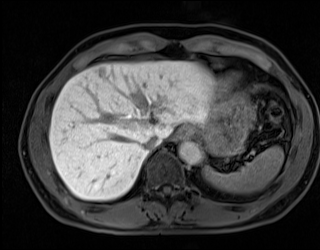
Hepatobiliary-phase MRI of the liver with Gd-EOB-DTPA, axial slice.
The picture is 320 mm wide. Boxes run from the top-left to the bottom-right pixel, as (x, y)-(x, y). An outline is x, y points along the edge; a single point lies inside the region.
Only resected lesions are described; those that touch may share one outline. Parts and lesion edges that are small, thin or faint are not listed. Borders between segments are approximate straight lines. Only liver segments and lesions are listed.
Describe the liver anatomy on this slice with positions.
S1 is seen at outline (158, 122) (169, 122) (172, 125) (173, 130) (158, 144) (157, 144) (156, 143) (157, 138) (155, 136) (149, 136) (146, 128) (150, 123) (157, 123). S2 occupies outline (161, 60) (181, 60) (200, 63) (208, 68) (213, 76) (214, 82) (213, 92) (207, 103) (205, 121) (203, 123) (180, 122) (172, 124) (169, 121) (158, 121) (149, 116) (145, 63) (147, 61). S4 lies at outline (111, 62) (145, 62) (146, 100) (148, 104) (147, 119) (150, 122) (145, 129) (76, 76) (88, 68). S7: outline (49, 137) (140, 143) (142, 148) (148, 153) (141, 163) (131, 186) (120, 198) (108, 202) (86, 200) (73, 195) (58, 175) (49, 151). S8 occupies outline (73, 74) (115, 106) (120, 112) (143, 128) (149, 138) (145, 142) (134, 142) (47, 136) (47, 125) (53, 101) (61, 87).
No resected lesion lies on this slice.